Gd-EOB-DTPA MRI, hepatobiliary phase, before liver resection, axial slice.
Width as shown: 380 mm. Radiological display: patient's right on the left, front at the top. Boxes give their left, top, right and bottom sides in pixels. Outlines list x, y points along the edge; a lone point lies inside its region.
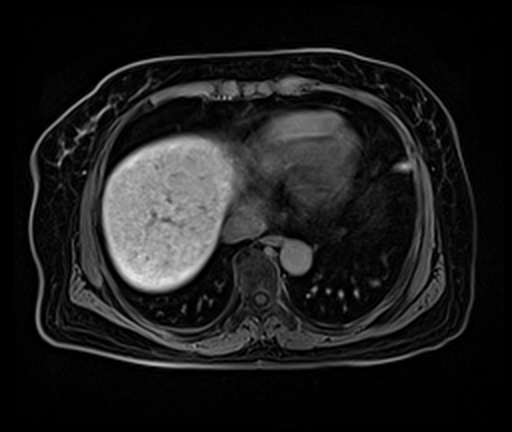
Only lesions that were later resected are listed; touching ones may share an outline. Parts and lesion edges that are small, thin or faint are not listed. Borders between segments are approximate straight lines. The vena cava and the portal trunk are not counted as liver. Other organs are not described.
Located structures:
- Liver: left=102, top=136, right=235, bottom=289
This slice passes through no resected lesion.